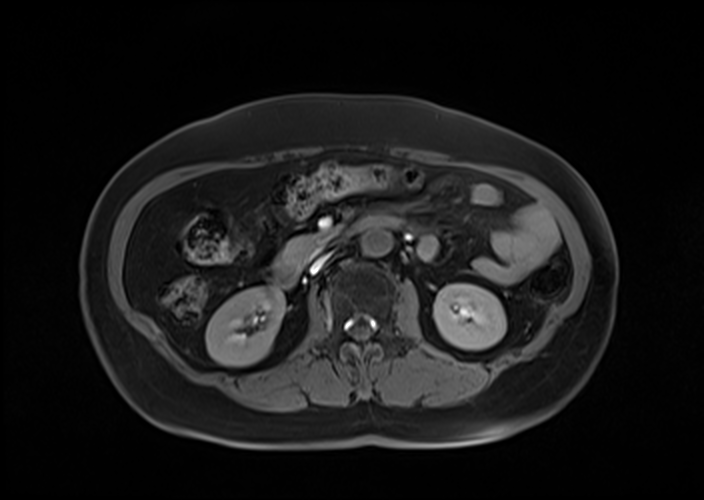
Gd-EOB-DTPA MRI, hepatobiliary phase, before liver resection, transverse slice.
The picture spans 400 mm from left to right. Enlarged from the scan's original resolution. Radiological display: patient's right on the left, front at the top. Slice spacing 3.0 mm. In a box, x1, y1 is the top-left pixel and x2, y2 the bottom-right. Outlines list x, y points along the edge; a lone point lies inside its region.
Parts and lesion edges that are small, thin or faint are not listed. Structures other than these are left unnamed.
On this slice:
- Right paraspinal muscle group (erector spinae): x1=242 y1=354 x2=355 y2=411
- Left paraspinal muscle group (erector spinae): x1=370 y1=350 x2=483 y2=407